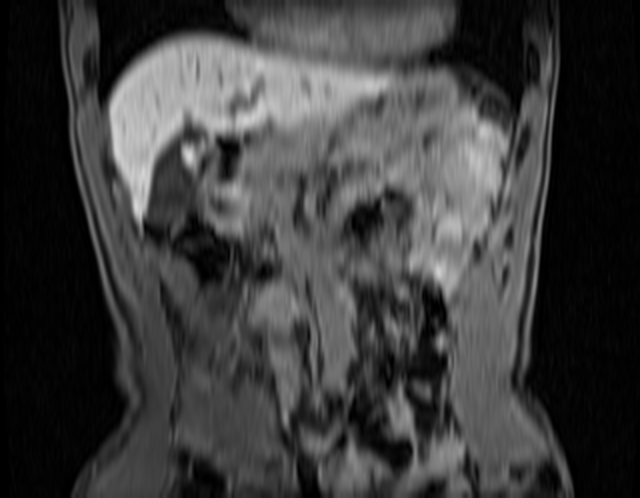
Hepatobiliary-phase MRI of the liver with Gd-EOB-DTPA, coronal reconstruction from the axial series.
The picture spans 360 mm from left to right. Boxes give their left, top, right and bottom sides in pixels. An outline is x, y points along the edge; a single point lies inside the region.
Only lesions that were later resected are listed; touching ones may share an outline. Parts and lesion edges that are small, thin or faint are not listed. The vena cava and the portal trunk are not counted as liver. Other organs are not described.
The liver is seen at outline (193, 31) (238, 37) (245, 50) (262, 50) (265, 56) (330, 56) (333, 62) (388, 68) (391, 91) (344, 117) (309, 123) (306, 130) (205, 136) (200, 123) (187, 123) (159, 150) (145, 216) (135, 223) (126, 182) (112, 160) (104, 101) (149, 44) (160, 44) (163, 37) (190, 37).
No lesion that was later resected is cut by this slice.